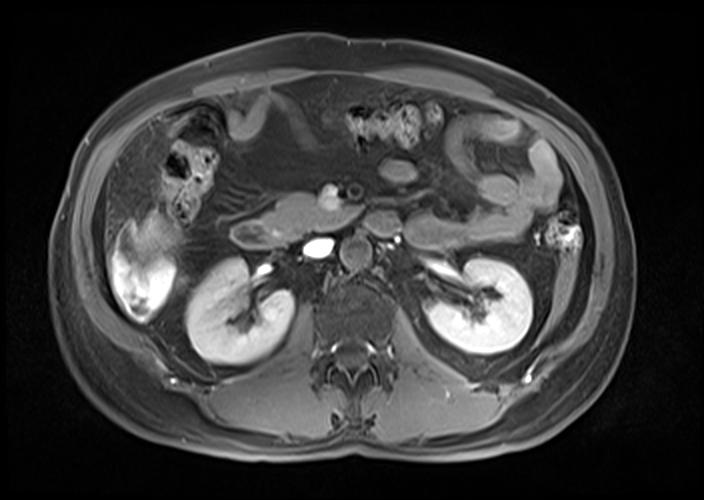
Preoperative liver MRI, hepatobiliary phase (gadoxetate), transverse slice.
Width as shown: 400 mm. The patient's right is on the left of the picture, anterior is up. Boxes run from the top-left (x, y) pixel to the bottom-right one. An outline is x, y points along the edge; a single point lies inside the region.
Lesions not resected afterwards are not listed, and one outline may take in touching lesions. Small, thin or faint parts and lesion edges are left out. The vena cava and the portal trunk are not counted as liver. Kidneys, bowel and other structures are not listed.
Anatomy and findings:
- Liver: outline 148,212 159,212 177,228 175,243 167,244 167,253 177,263 161,305 151,319 142,319 132,317 114,289 114,250 124,222 135,216 137,228 146,221
- Spleen: outline 564,262 573,262 575,264 575,277 571,282 569,297 563,311 553,322 553,327 546,331 544,324 554,305 552,299 554,280 558,268
- Right back muscle group (paraspinal): outline 288,382 309,386 314,396 326,386 341,390 343,407 337,410 341,415 334,413 323,433 284,435 281,431 234,429 208,403 208,394 235,394 242,388
- Left back muscle group (paraspinal): outline 394,386 497,398 499,407 483,427 473,431 418,433 399,441 370,437 368,430 374,425 374,418 368,415 360,419 360,396 372,388 381,388 384,394 391,396
- Liver lesion: outline 148,212 159,212 177,228 175,243 167,244 167,253 177,263 161,305 151,319 142,319 132,317 114,289 114,250 124,222 135,216 137,228 146,221; 62 mm across on this slice